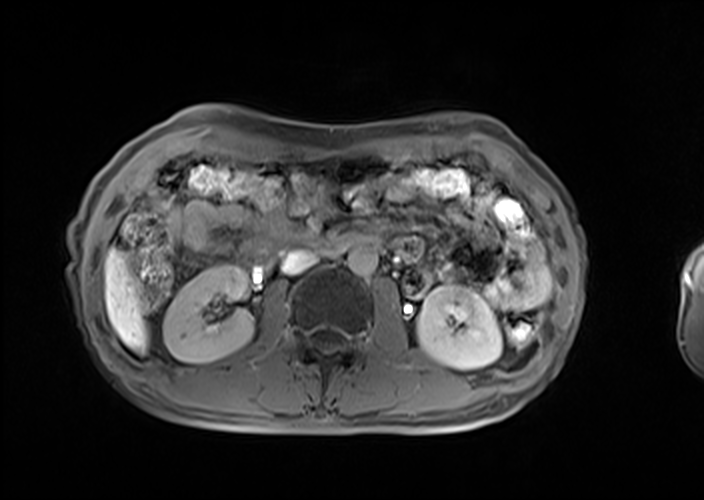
Preoperative liver MRI, hepatobiliary phase (gadoxetate), axial slice.
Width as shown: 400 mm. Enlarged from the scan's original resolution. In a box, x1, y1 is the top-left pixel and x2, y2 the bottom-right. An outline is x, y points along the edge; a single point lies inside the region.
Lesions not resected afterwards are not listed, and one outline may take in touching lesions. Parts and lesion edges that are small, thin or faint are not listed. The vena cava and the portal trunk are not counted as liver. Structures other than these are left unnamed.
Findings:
- Liver: outline 114,248 119,250 123,267 135,286 135,299 141,308 147,330 147,353 136,353 130,349 108,315 104,260
- Right paraspinal muscle group: (273, 386)
- Left paraspinal muscle group: outline 370,360 409,370 410,374 451,376 463,382 465,391 455,401 419,413 370,411 340,415 328,401 334,378 353,374 358,366
This slice passes through no resected lesion.